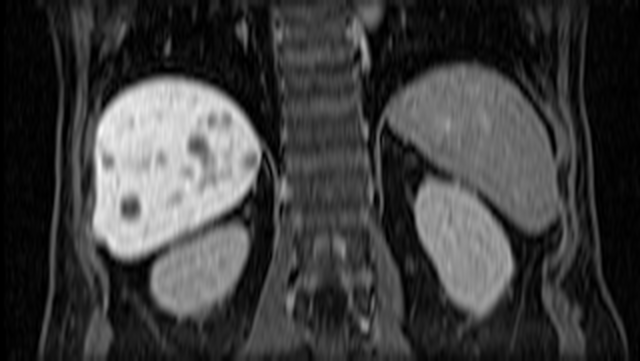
Preoperative liver MRI, hepatobiliary phase (gadoxetate), coronal reconstruction from the axial series.
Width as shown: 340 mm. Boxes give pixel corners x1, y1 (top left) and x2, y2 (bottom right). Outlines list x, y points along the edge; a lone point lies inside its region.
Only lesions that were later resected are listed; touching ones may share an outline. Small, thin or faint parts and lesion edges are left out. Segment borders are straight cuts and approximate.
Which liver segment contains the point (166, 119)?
Segment VII.
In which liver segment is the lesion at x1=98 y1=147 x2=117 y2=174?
Segment VI with extension into segment VII.
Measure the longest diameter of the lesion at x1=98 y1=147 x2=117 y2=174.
About 17 mm.
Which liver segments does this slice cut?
Segments VI and VII.
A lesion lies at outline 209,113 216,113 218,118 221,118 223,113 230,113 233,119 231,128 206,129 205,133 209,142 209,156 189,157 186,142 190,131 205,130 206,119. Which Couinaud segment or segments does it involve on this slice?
Segment VII.
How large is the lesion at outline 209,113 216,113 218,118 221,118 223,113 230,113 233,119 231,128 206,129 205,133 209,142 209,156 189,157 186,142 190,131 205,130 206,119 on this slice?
About 32 mm.
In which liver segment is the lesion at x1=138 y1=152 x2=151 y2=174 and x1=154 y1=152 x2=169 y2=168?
Segment VI, partly also segment VII.
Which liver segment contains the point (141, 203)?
Segment VI.
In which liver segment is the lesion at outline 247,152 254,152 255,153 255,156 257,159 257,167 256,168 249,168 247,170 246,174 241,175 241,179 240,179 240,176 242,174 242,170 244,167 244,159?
Segment VI, extending into segment VII.
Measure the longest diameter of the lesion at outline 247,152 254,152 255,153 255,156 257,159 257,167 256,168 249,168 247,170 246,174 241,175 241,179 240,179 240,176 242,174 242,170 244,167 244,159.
About 13 mm.
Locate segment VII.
Outline 151,79 184,79 187,85 220,90 227,102 233,102 241,113 247,114 245,122 255,131 261,157 96,157 100,125 112,102 118,102 127,90 148,85.
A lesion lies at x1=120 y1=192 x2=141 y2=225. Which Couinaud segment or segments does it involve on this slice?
Segment VI.
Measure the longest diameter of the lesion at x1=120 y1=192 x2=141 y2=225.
About 19 mm.